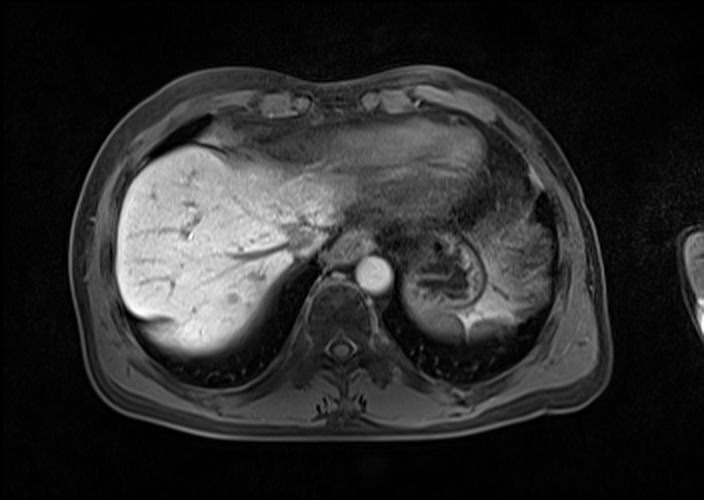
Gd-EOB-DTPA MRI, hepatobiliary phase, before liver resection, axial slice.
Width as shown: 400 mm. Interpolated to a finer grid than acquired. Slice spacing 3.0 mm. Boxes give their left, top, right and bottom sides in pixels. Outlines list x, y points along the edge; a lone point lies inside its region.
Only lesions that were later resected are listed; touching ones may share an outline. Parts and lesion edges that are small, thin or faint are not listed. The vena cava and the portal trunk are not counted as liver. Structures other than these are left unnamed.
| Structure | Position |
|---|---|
| liver | left=114, top=146, right=339, bottom=351 |
No lesion that was later resected is cut by this slice.